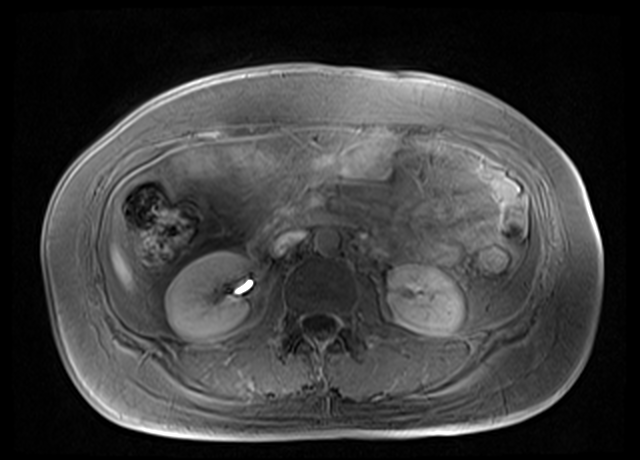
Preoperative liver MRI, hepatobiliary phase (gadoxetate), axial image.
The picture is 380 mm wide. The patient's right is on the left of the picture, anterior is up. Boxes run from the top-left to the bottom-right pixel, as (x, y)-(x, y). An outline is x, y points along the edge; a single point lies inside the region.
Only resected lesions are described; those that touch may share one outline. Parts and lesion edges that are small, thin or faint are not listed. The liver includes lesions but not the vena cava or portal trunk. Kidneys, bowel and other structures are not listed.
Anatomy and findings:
- Right paraspinal musculature: (176, 344)-(309, 397)
- Left paraspinal musculature: (330, 344)-(467, 399)